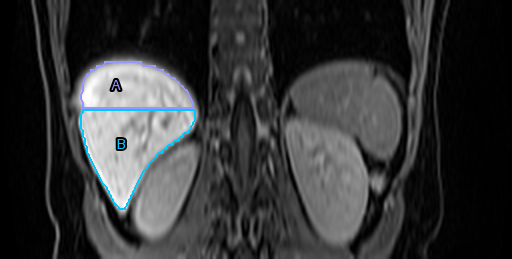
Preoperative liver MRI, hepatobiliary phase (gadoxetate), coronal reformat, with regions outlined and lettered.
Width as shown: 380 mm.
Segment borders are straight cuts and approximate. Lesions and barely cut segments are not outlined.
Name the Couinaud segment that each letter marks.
A: segment VII
B: segment VI